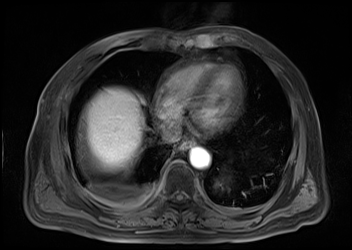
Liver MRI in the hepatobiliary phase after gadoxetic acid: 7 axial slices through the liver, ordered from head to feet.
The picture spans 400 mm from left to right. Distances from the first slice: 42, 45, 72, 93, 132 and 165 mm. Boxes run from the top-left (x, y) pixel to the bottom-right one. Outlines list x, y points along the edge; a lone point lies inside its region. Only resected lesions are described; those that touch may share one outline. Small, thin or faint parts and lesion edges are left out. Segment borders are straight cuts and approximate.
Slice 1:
Seen here: S4, S7 and S8.
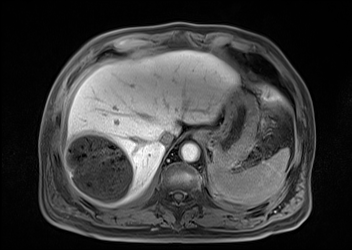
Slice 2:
Seen here: S1, S2, S4, S7 and S8. Hepatic lesion at (64, 133) to (133, 203), in S7, longest diameter 90 mm here, hypointense relative to the liver.
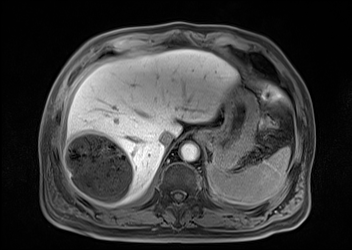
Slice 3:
Seen here: S1, S2, S4, S7 and S8. Hepatic lesion at (64, 130) to (134, 204), in S7, longest diameter 93 mm here, hypointense to the surrounding liver.
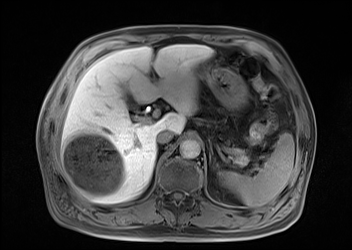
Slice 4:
Seen here: S1, S3, S4, S5 and S6. Hepatic lesion at (61, 132) to (125, 197), lying in S6, measuring 81 mm on this slice, hypointense to the surrounding liver.
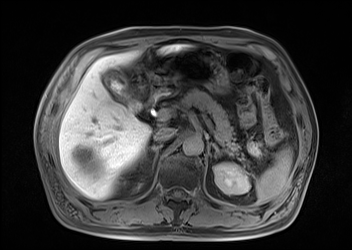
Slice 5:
Seen here: S3, S4, S5 and S6. Hepatic lesion at (70, 142) to (101, 174), located in S6, 40 mm across on this slice, darker than the surrounding parenchyma.
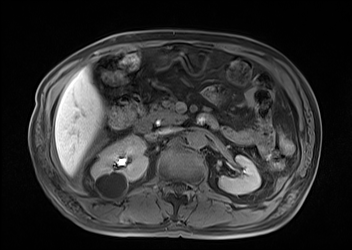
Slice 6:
Seen here: S5 and S6.
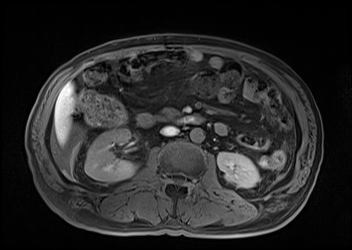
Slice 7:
Seen here: the liver.
Summary: hepatic lesion in S7 with extension into S6, up to 93 mm across; later resected. Histology of the resected specimen: solitary necrotic nodules of the liver. Pathology of the surrounding liver: hepatitis.